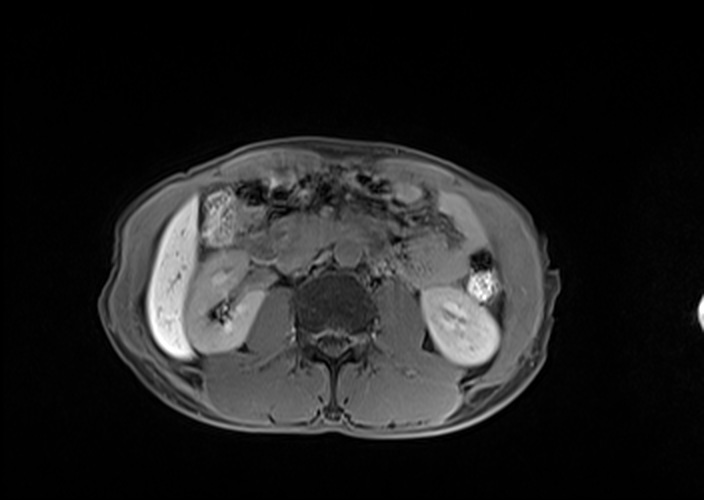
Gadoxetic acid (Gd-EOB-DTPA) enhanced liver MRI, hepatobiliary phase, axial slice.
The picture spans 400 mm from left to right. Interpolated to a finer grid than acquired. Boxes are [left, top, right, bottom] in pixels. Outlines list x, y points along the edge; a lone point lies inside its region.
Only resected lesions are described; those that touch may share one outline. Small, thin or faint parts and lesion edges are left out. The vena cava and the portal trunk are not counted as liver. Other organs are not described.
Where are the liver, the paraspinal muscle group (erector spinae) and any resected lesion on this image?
The liver is seen at outline 192,200 197,204 195,253 181,306 181,329 191,353 180,357 164,349 156,339 150,323 148,296 164,234 174,216. The right paraspinal muscle group (erector spinae) occupies outline 294,346 299,346 302,370 311,370 314,366 329,370 325,376 329,384 329,401 311,419 278,421 274,417 273,421 230,421 210,401 210,378 223,380 265,372 282,352. The left paraspinal muscle group (erector spinae) is seen at outline 372,352 379,352 390,362 405,368 409,372 408,380 437,378 459,388 457,405 447,415 415,427 366,427 356,421 349,411 342,409 340,374 346,368 367,374 368,366 372,365.